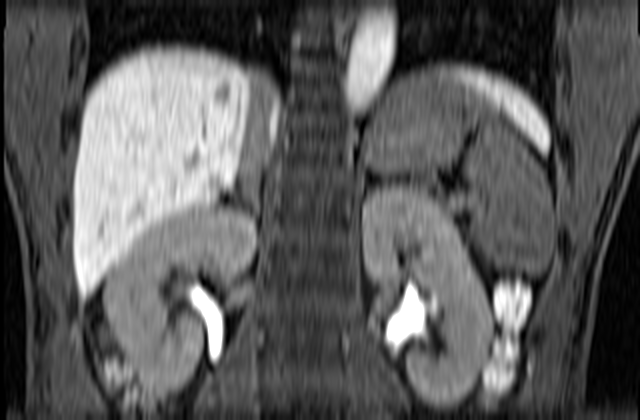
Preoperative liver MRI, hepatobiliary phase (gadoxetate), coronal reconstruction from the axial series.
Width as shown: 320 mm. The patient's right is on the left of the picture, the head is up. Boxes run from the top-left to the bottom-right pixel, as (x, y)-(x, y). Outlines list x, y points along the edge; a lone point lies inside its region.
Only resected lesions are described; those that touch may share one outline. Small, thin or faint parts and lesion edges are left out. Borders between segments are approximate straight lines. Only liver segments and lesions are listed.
{"segment II": "outline (459, 70) (482, 70) (485, 77) (498, 77) (501, 84) (520, 91) (543, 120) (547, 139) (531, 139) (504, 104) (463, 83)", "segment VI": "outline (76, 181) (225, 182) (225, 187) (215, 188) (208, 202) (191, 202) (188, 209) (175, 209) (172, 216) (161, 216) (158, 223) (141, 230) (121, 257) (105, 267) (91, 292) (81, 293) (74, 264)", "segment VII": "(76, 49)-(247, 181)"}
No lesion that was later resected is cut by this slice.